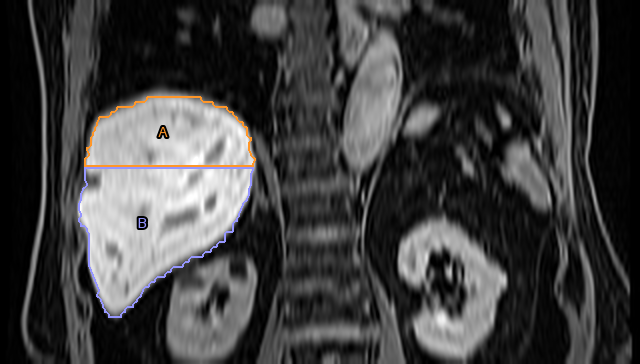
Hepatobiliary-phase MRI of the liver with Gd-EOB-DTPA, coronal reconstruction from the axial series, with regions outlined and lettered.
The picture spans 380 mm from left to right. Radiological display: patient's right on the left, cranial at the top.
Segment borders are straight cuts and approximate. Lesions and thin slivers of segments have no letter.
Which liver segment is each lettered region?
A: segment VII (right posterior section, superior)
B: segment VI (right posterior section, inferior)